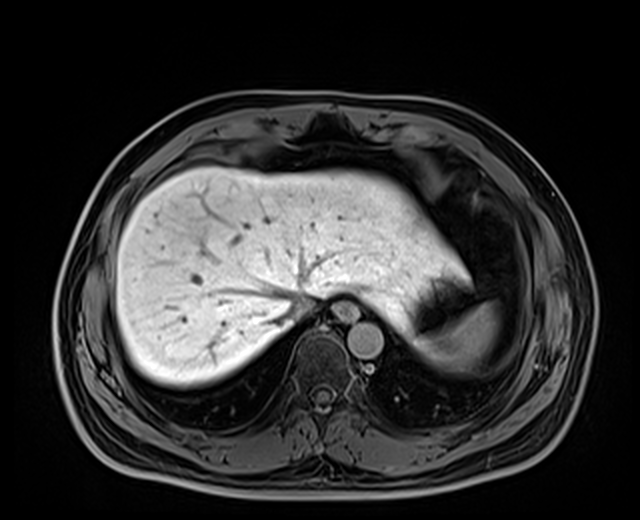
Preoperative liver MRI, hepatobiliary phase (gadoxetate), transverse slice.
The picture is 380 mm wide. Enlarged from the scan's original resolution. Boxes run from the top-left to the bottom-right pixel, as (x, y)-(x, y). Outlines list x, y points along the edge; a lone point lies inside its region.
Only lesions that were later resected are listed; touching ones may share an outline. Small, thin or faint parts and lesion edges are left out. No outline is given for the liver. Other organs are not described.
The spleen is seen at outline (482, 310) (493, 312) (493, 333) (489, 343) (475, 357) (454, 361) (432, 351) (432, 340) (457, 332).